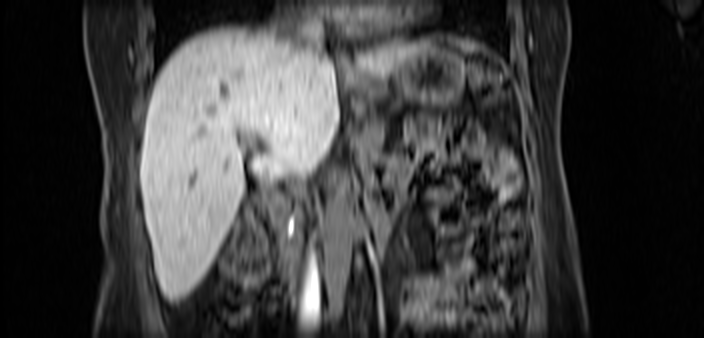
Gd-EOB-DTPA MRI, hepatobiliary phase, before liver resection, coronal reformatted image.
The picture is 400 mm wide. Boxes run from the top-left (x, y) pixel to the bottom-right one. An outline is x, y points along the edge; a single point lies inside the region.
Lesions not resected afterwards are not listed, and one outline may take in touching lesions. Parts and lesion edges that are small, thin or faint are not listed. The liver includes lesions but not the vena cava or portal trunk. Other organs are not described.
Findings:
- Liver: outline 215,26 276,32 289,43 291,58 326,58 333,64 339,120 329,151 304,179 292,173 257,179 248,165 264,151 262,143 256,136 243,143 245,183 235,220 207,278 180,305 171,305 160,289 138,178 144,128 154,80 168,59 195,32 212,32 and point (372, 65)
No resected lesion lies on this slice.